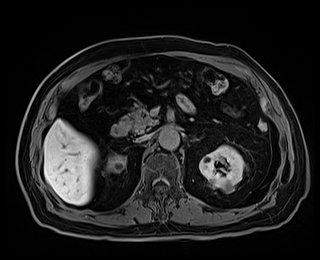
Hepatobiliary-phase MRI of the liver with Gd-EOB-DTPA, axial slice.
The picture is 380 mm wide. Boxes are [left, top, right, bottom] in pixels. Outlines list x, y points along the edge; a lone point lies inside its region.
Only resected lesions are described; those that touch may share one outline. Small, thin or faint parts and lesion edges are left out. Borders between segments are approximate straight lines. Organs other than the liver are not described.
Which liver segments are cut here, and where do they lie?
Segment V (right anterior section, inferior) lies at outline 57,118 61,118 73,129 90,140 97,150 97,158 44,158 45,138. Segment VI (right posterior section, inferior) is seen at outline 45,159 97,159 98,162 95,164 93,170 94,193 91,199 83,205 75,205 64,200 52,188 45,177.
No lesion that was later resected is cut by this slice.